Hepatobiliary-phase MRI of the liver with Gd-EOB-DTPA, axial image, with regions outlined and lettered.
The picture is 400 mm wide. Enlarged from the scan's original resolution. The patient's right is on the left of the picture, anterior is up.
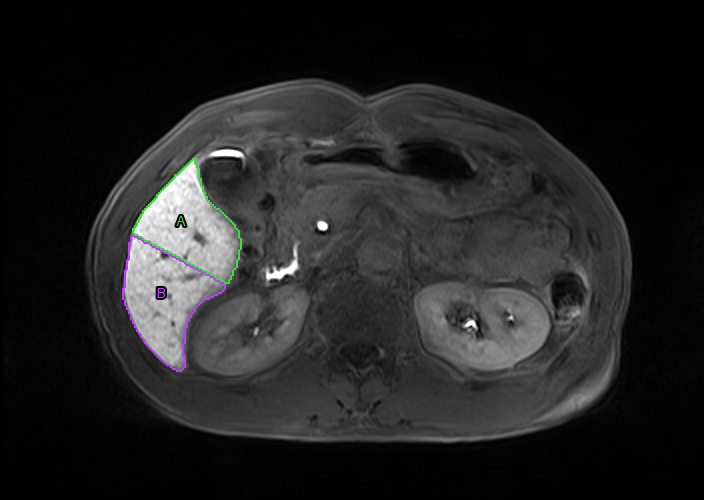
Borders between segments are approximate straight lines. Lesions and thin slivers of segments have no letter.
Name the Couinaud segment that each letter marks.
A: segment V (right anterior section, inferior)
B: segment VI (right posterior section, inferior)